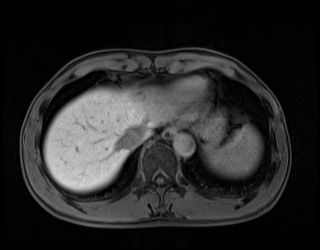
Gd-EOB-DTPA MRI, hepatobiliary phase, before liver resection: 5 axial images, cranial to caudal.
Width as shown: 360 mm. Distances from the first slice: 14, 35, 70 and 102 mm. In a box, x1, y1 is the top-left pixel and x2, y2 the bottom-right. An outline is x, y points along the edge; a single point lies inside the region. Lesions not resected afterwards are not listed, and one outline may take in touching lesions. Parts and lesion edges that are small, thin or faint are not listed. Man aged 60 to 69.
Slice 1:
Seen here: the liver.
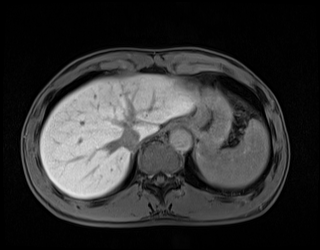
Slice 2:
Seen here: the liver.
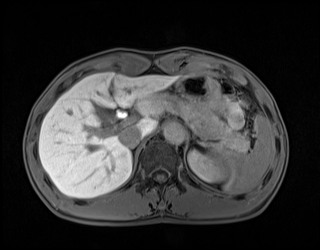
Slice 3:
Seen here: the liver. Hepatic lesion at x1=65 y1=107 x2=73 y2=116, longest diameter 11 mm here, hypointense relative to the liver.
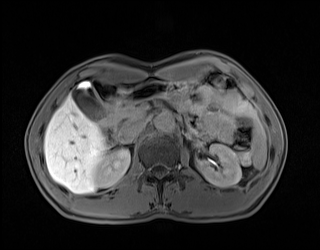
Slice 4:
Seen here: the liver.
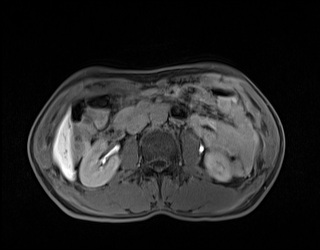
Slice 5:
Seen here: the liver.
Summary: hepatic lesion, up to 11 mm across; later resected. Pathology after resection: hepatocellular carcinoma. Pathology of the surrounding liver: fibrosis or cirrhosis.